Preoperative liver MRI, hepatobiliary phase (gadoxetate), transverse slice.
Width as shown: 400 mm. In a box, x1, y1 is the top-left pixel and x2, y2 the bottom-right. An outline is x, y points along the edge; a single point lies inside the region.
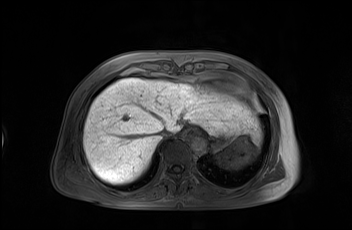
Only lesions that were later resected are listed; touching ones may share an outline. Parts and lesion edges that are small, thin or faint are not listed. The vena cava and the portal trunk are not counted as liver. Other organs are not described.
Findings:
- Liver: outline 125,78 167,80 187,84 199,92 218,94 240,103 250,114 250,118 229,129 212,131 197,121 181,117 176,120 176,123 180,124 178,131 172,132 164,126 157,132 161,140 156,144 146,167 138,175 128,181 111,182 101,178 88,160 84,127 90,107 98,94
- Spleen: outline 242,137 244,137 247,140 252,148 252,154 248,161 244,165 233,168 226,168 221,166 218,162 216,155 223,150 229,148
This slice passes through no resected lesion.